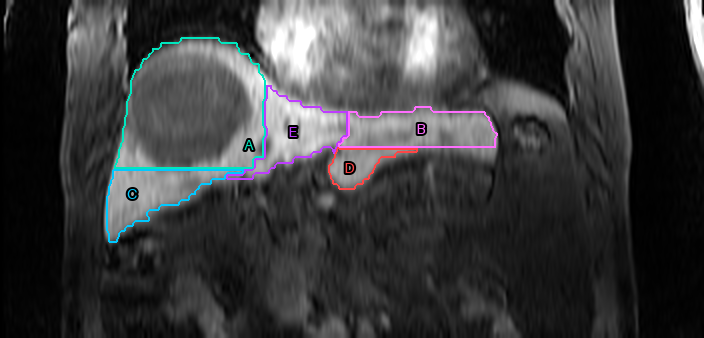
Liver MRI in the hepatobiliary phase after gadoxetic acid, coronal reconstruction from the axial series, with regions outlined and lettered.
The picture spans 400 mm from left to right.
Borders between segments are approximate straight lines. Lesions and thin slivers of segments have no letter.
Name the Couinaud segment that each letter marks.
A: segment VIII (right anterior section, superior)
B: segment II (left lateral section, superior)
C: segment V (right anterior section, inferior)
D: segment III (left lateral section, inferior)
E: segment IV (left medial section)